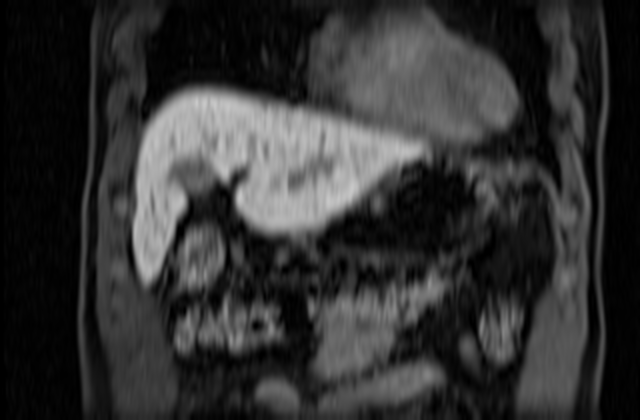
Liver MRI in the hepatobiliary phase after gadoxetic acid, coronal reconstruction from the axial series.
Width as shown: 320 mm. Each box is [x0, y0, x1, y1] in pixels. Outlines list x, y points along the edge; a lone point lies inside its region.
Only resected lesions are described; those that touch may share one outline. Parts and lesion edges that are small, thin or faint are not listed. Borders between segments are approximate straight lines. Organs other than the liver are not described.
{"Couinaud segment II": "outline 311,112 330,112 333,119 376,119 379,126 388,126 391,133 418,133 421,140 427,141 425,152 286,153 286,148 310,124", "Couinaud segment III": "[234, 153, 421, 230]", "Couinaud segment IV": "outline 193,91 250,91 261,105 308,112 309,124 282,160 238,188 236,181 223,181 208,160 173,161 150,138 156,113 171,98 190,98", "Couinaud segment V": "[132, 146, 185, 286]"}
No lesion that was later resected is cut by this slice.